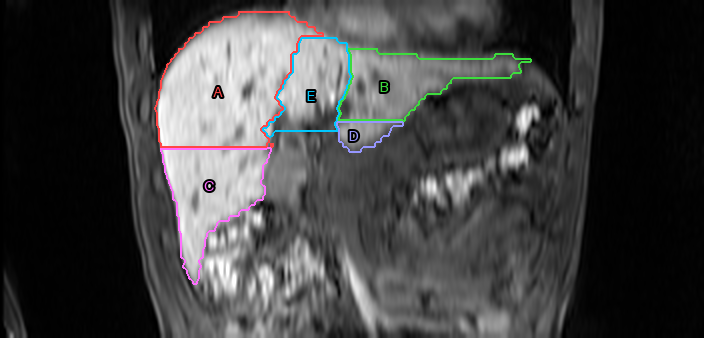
Liver MRI in the hepatobiliary phase after gadoxetic acid, coronal reconstruction from the axial series, with regions outlined and lettered.
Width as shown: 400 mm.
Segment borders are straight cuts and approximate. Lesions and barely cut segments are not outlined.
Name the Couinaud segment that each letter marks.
A: segment VIII
B: segment II
C: segment V
D: segment III
E: segment IV